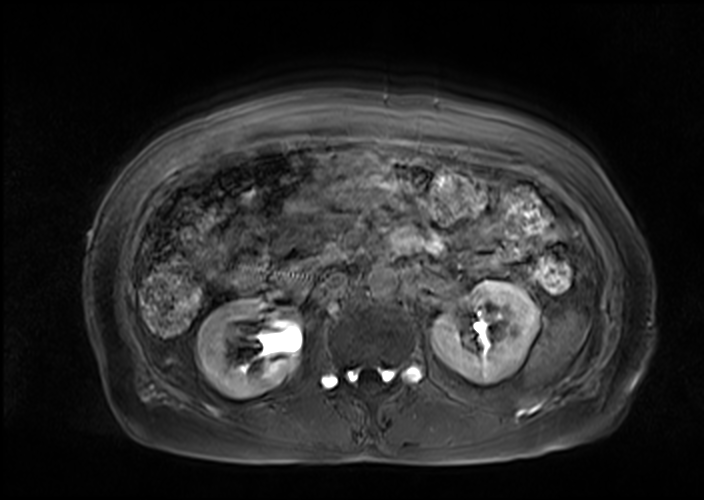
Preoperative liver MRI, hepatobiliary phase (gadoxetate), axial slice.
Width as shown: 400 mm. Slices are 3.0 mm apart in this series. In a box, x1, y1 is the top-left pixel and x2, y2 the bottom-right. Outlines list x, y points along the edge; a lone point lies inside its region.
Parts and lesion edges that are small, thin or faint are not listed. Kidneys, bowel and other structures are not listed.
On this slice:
- Spleen: x1=530 y1=320 x2=571 y2=379
- Right back muscle group (paraspinal): (310, 420)
- Left back muscle group (paraspinal): (430, 422)